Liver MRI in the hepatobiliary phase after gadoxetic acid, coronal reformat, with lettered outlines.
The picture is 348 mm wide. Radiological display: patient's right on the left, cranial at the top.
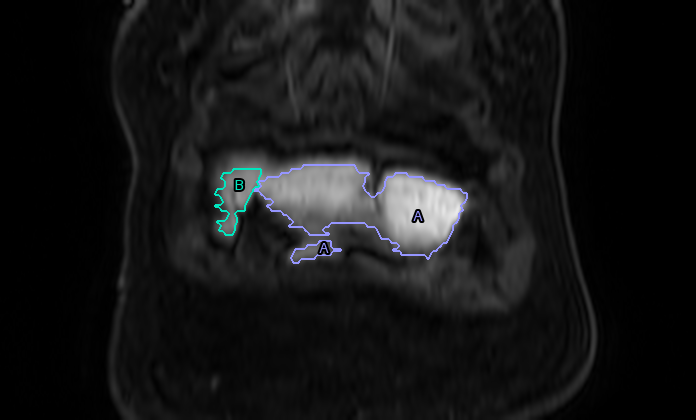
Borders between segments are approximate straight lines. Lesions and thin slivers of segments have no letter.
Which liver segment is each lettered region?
A: segment 3
B: segment 4